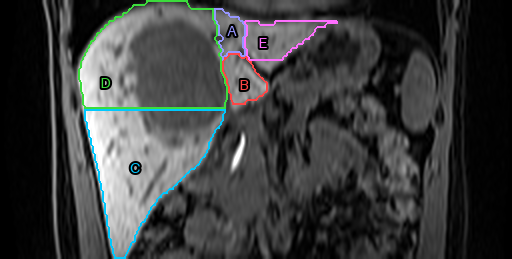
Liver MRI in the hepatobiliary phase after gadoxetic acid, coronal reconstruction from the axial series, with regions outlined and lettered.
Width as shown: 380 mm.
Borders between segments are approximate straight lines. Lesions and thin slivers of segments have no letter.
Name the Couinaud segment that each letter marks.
A: segment 4
B: segment 1
C: segment 5
D: segment 8
E: segment 2